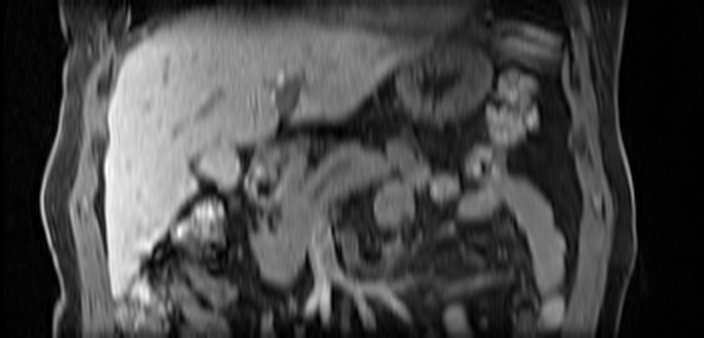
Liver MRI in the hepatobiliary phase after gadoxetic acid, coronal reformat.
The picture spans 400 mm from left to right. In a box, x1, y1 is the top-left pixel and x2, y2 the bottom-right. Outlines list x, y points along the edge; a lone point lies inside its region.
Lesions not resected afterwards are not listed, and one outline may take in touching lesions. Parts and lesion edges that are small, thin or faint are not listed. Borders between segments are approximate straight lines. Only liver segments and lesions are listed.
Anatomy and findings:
- Segment II: outline 296,16 322,16 325,21 336,21 337,32 380,32 383,37 430,37 431,40 426,52 415,52 412,57 393,62 371,88 369,84 294,83
- Segment III: outline 304,85 369,85 369,88 344,115 307,115 305,120 296,120 294,112
- Segment IV: outline 219,5 244,5 247,11 277,11 279,16 295,16 293,83 275,85 277,120 269,135 261,136 258,142 231,142 218,130
- Segment V: outline 110,127 217,127 229,138 189,159 189,172 195,180 193,194 177,207 149,252 141,254 137,273 127,281 122,300 114,299 108,267 104,165
- Segment VIII: outline 183,5 217,6 217,126 109,126 110,101 124,59 142,40 138,35 140,27 145,21 152,21 158,11 180,11